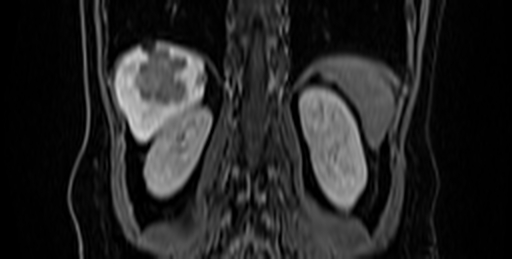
Gadoxetic acid (Gd-EOB-DTPA) enhanced liver MRI, hepatobiliary phase, coronal reformat.
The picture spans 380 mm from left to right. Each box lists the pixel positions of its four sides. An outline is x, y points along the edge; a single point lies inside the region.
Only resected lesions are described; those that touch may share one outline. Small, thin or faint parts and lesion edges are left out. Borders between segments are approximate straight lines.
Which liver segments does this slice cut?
Segments VI and VII.
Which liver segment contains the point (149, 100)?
Segment VI.
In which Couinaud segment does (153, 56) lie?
Segment VII.
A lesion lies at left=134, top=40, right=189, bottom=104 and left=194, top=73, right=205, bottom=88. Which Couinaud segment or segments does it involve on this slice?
Segments VI and VII.
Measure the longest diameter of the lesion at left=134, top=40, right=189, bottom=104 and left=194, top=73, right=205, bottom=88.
About 58 mm (largest piece).
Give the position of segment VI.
left=116, top=73, right=205, bottom=141.